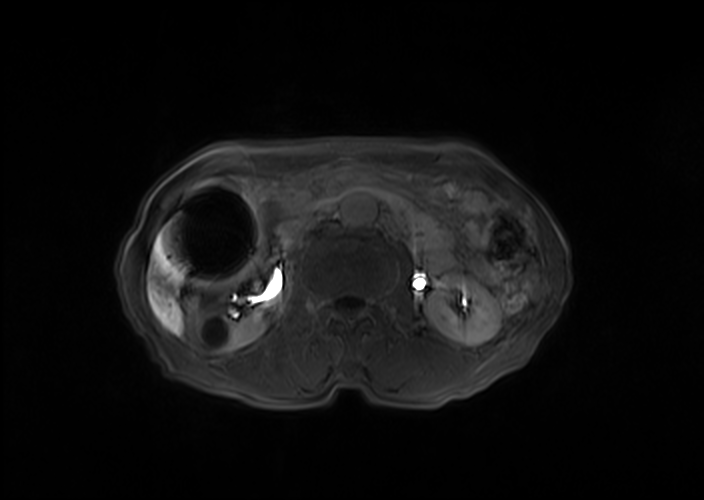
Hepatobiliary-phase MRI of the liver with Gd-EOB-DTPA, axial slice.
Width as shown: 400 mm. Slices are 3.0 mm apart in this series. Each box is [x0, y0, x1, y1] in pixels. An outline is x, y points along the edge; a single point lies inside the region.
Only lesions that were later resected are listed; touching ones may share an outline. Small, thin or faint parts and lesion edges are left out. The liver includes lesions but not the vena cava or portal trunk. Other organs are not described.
On this slice:
- Liver: [148, 236, 183, 335]
- Right back muscle group (paraspinal): (290, 364)
- Left back muscle group (paraspinal): [360, 334, 479, 393]